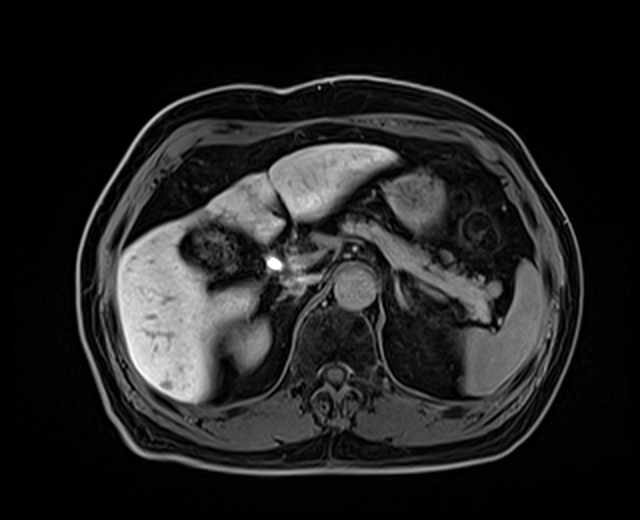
Gadoxetic acid (Gd-EOB-DTPA) enhanced liver MRI, hepatobiliary phase, transverse slice.
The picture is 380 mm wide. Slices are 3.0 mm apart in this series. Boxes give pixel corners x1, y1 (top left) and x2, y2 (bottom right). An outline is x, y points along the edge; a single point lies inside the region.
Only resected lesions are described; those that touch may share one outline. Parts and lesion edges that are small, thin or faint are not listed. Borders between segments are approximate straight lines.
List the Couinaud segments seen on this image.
Segments III, IV, V and VI.
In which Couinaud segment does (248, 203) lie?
Segment IV.
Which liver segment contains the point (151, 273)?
Segment V.
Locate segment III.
x1=270 y1=144 x2=395 y2=219.